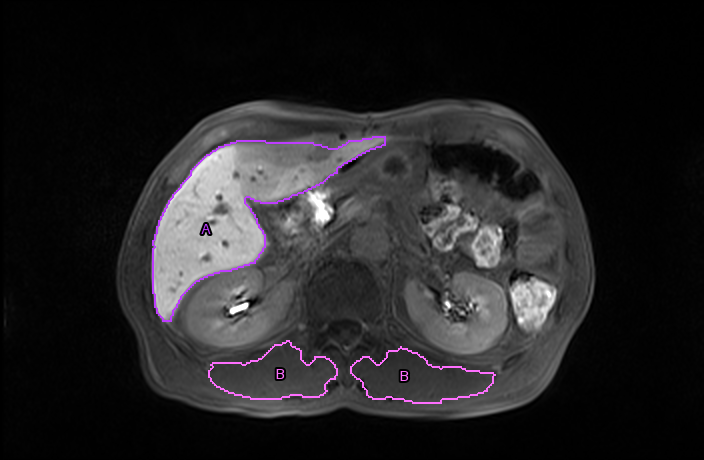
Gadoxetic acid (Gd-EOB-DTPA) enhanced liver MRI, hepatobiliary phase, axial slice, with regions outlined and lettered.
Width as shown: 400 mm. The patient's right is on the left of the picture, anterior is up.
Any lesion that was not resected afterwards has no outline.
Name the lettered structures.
A: liver
B: paraspinal muscle group (erector spinae)